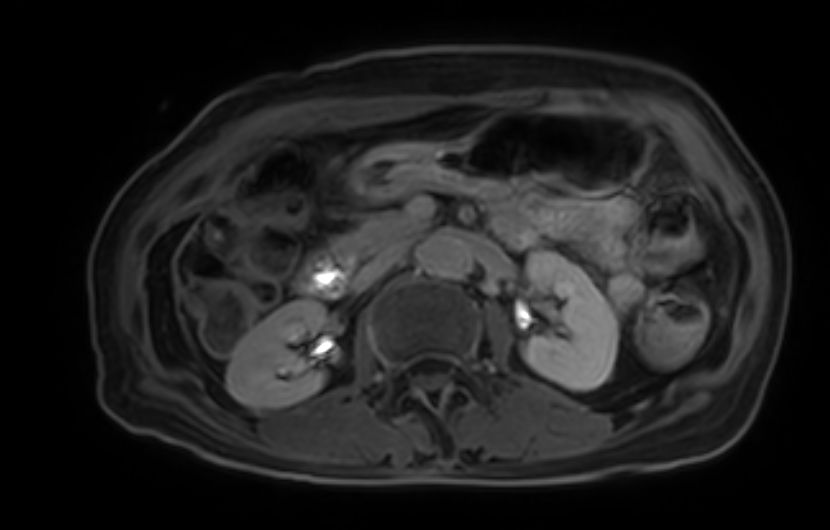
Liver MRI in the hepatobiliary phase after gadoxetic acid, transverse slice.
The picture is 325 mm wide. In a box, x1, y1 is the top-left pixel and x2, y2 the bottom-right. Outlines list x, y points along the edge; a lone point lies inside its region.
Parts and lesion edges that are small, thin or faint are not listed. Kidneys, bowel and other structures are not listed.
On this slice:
- Right paraspinal musculature: (348, 434)
- Left paraspinal musculature: x1=449 y1=398 x2=611 y2=460